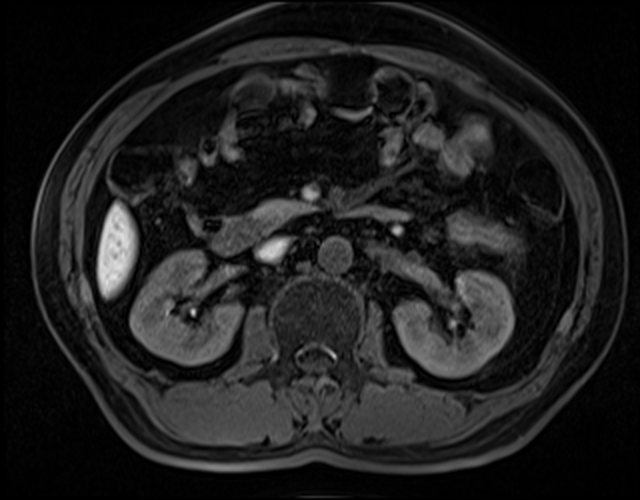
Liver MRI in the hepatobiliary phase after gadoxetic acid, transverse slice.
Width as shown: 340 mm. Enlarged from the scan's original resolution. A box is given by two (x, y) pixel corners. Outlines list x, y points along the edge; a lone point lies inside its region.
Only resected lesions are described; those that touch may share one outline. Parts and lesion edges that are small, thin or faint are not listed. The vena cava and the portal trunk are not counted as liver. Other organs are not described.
The liver occupies outline (118, 202) (135, 226) (137, 251) (131, 262) (131, 277) (113, 301) (106, 301) (98, 287) (98, 254) (104, 222). The right paraspinal muscle group (erector spinae) lies at outline (262, 380) (274, 388) (301, 386) (311, 392) (311, 407) (297, 414) (295, 433) (285, 443) (272, 445) (266, 437) (251, 443) (210, 445) (182, 435) (160, 411) (162, 396) (174, 386) (192, 382) (231, 386). Left paraspinal muscle group (erector spinae): outline (368, 382) (403, 384) (408, 390) (453, 396) (469, 412) (471, 423) (455, 435) (425, 443) (392, 443) (379, 435) (352, 443) (342, 431) (342, 416) (326, 411) (326, 392) (343, 388) (361, 402) (362, 388).